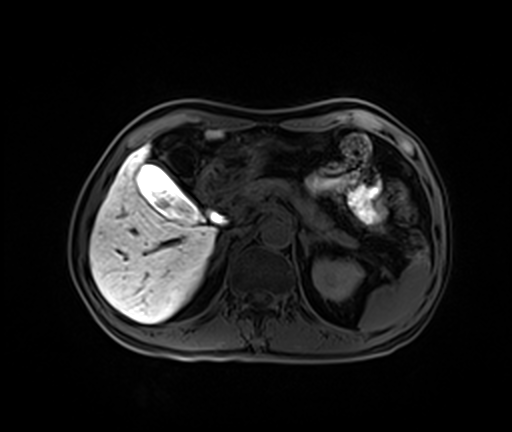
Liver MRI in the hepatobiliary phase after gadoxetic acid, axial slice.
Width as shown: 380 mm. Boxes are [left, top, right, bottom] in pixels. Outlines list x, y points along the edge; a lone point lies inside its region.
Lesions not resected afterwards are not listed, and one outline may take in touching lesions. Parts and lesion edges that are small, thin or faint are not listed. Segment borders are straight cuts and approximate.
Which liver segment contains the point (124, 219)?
Segment V.
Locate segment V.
Outline 124,164 133,170 131,177 139,197 158,216 180,226 213,228 213,241 170,241 90,247 98,210.
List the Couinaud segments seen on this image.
Segments IV, V and VI.
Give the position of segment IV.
Outline 140,148 147,148 147,153 145,154 145,157 137,164 137,167 135,169 132,169 131,167 128,167 124,162 126,161 126,158 130,154 133,154 136,150 139,150.